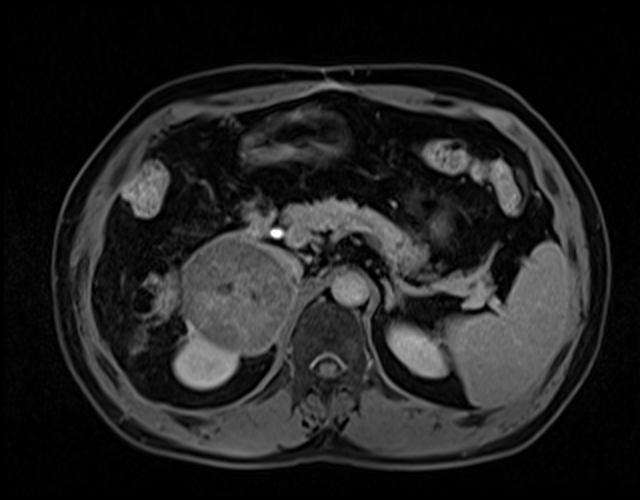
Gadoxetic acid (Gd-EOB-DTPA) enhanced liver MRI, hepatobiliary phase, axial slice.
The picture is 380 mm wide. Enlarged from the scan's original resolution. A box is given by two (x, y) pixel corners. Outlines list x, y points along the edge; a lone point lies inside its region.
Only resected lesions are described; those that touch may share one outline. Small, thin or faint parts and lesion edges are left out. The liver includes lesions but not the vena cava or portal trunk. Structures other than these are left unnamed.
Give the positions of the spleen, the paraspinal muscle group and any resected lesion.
The spleen occupies outline (548, 244) (557, 246) (569, 278) (565, 325) (539, 371) (521, 391) (493, 405) (472, 401) (458, 373) (448, 328) (503, 314) (518, 272) (538, 248). Right paraspinal muscle group: outline (280, 388) (291, 392) (292, 408) (308, 394) (317, 396) (321, 404) (321, 421) (305, 432) (305, 441) (291, 447) (278, 445) (275, 453) (260, 453) (222, 449) (196, 433) (202, 424) (213, 424) (269, 400). Left paraspinal muscle group: outline (368, 392) (383, 396) (424, 422) (477, 429) (437, 453) (378, 453) (344, 435) (349, 415) (343, 423) (337, 417) (330, 421) (334, 394) (351, 396) (351, 411) (355, 412) (360, 396). The lesion is seen at outline (226, 234) (237, 234) (263, 248) (297, 280) (297, 307) (293, 315) (273, 343) (255, 351) (226, 351) (200, 339) (184, 317) (182, 284) (188, 262) (200, 248), 72 mm across on this slice.